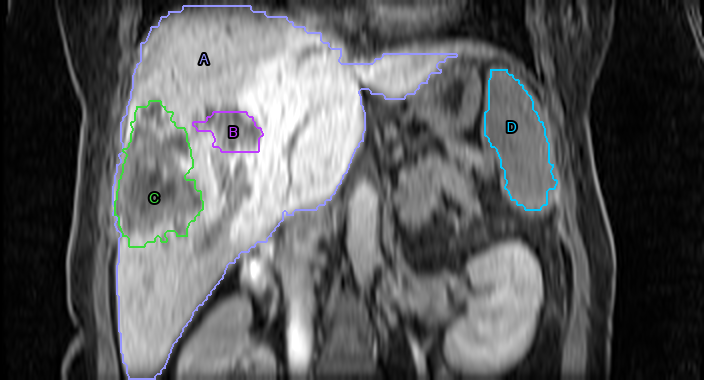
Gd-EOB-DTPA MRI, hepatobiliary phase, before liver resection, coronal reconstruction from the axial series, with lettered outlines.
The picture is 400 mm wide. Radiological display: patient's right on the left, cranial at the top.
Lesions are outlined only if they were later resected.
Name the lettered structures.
A: liver
B: focal liver lesion (later resected)
C: focal liver lesion (later resected)
D: spleen